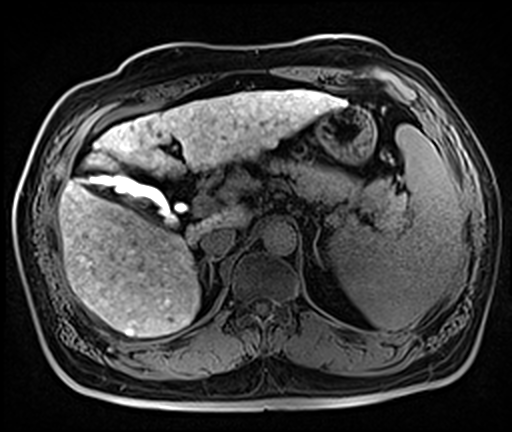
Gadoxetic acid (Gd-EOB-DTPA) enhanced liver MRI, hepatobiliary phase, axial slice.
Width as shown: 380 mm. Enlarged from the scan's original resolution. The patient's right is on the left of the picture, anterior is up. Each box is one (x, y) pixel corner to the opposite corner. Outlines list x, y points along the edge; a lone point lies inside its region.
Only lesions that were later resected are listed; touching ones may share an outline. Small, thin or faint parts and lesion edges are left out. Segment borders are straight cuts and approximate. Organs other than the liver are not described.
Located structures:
- Segment I (caudate lobe): (234, 216)
- Segment III (left lateral section, inferior): outline 266,90 311,90 339,98 345,105 330,107 314,115 297,129 282,135 271,147 260,147 253,153 236,155 207,167 192,167 186,161 182,142 172,135 162,117 164,112 196,100
- Segment IV (left medial section): outline 150,114 161,114 167,129 171,132 171,137 157,147 179,164 177,171 156,173 125,161 118,161 111,169 88,163 88,158 96,151 94,144 110,128
- Segment V (right anterior section, inferior): outline 70,182 77,182 92,196 117,204 137,214 148,224 183,238 187,244 187,251 124,259 81,269 66,269 64,242 60,229 60,200
- Segment VI (right posterior section, inferior): outline 178,252 189,252 191,256 191,267 199,288 199,303 187,325 163,335 140,337 128,335 112,327 80,299 72,289 66,271
This slice passes through no resected lesion.